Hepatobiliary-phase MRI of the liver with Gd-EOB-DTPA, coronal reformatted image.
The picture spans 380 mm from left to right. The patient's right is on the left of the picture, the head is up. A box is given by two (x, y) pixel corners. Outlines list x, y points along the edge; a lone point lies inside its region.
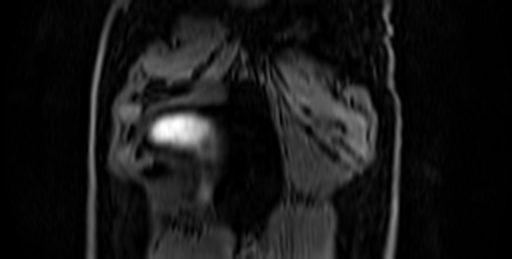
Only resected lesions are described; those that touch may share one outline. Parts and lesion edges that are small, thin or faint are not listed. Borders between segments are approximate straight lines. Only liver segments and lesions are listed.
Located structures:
- Segment 2: outline (179, 117) (194, 117) (196, 121) (204, 121) (205, 124) (172, 124)
- Segment 3: outline (171, 125) (206, 125) (209, 132) (198, 145) (187, 145) (177, 137) (166, 136)
- Segment 4: outline (165, 117) (176, 117) (177, 120) (173, 120) (171, 122) (164, 137) (157, 137) (154, 130) (158, 122) (163, 121)